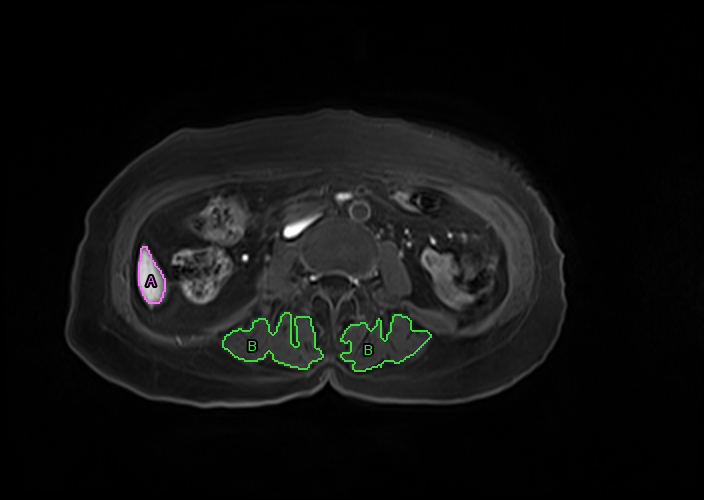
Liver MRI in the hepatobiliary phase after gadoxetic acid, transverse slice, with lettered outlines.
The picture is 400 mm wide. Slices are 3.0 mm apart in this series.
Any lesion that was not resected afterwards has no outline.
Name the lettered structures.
A: liver
B: paraspinal musculature